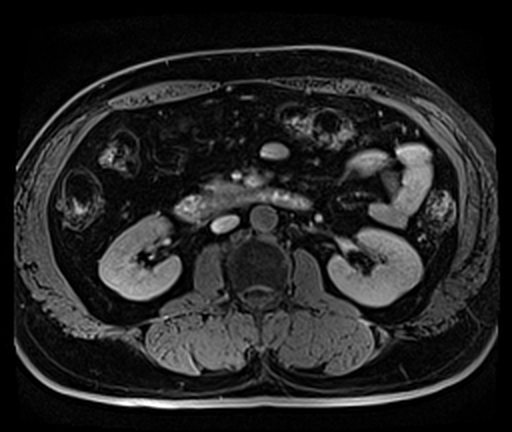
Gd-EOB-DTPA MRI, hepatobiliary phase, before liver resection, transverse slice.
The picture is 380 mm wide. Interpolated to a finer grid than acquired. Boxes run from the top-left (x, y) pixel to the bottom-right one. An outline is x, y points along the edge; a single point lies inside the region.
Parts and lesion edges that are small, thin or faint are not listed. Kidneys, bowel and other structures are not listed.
The right paraspinal muscle group (erector spinae) occupies (146, 314) to (257, 375). The left paraspinal muscle group (erector spinae) lies at (264, 312) to (373, 375).